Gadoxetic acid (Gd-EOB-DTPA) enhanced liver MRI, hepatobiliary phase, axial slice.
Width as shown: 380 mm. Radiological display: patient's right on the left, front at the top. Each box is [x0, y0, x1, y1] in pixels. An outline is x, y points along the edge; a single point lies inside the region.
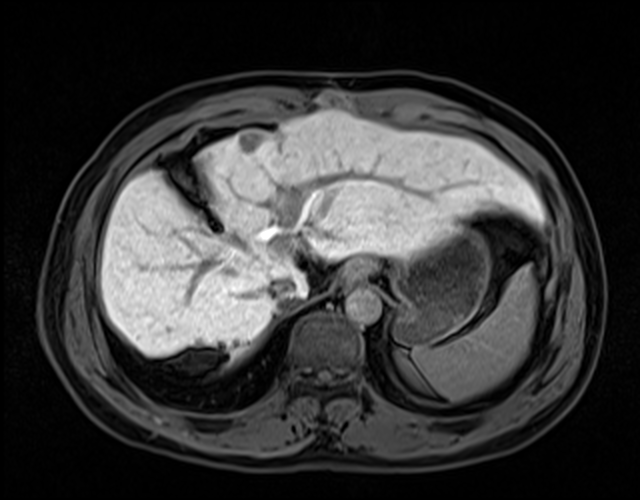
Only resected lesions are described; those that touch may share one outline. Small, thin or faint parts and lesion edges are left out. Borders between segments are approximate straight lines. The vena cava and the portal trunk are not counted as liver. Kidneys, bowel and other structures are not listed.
{"liver": "outline 330,110 481,146 529,186 541,221 488,203 411,255 324,257 306,237 298,183 281,194 263,237 305,272 307,295 274,277 267,295 275,307 251,339 142,351 112,321 102,289 122,190 157,172 219,232 200,152", "spleen": "outline 524,270 529,272 533,282 531,333 511,371 503,379 490,383 487,389 467,395 448,395 434,389 428,376 414,363 412,350 455,344 475,334 494,315 518,274"}
This slice passes through no resected lesion.